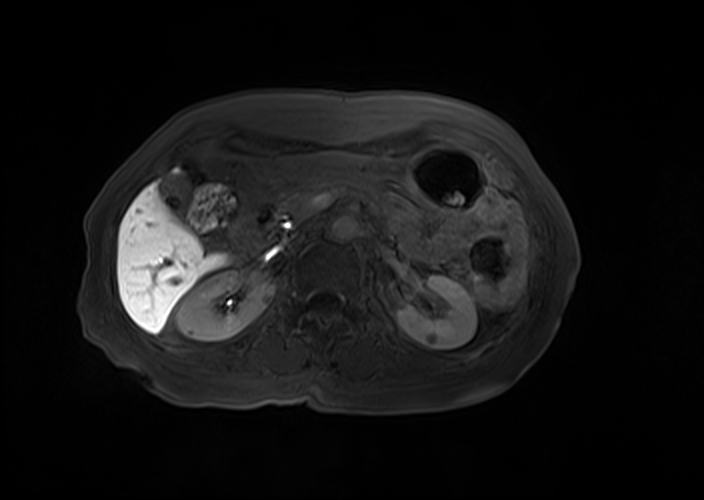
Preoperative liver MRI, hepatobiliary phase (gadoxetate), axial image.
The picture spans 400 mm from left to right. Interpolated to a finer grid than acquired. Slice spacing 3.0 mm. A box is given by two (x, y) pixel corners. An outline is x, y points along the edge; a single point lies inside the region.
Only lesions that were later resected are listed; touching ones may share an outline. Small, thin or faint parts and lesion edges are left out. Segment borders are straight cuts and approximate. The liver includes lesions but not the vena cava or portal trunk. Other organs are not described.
The liver occupies outline (158, 178) (161, 183) (157, 186) (157, 197) (165, 211) (195, 236) (204, 256) (225, 254) (227, 265) (198, 275) (179, 296) (163, 327) (157, 333) (148, 333) (130, 317) (120, 297) (118, 234) (130, 206). The right back muscle group (paraspinal) lies at (271, 352). The left back muscle group (paraspinal) is seen at (370, 356).
This slice passes through no resected lesion.